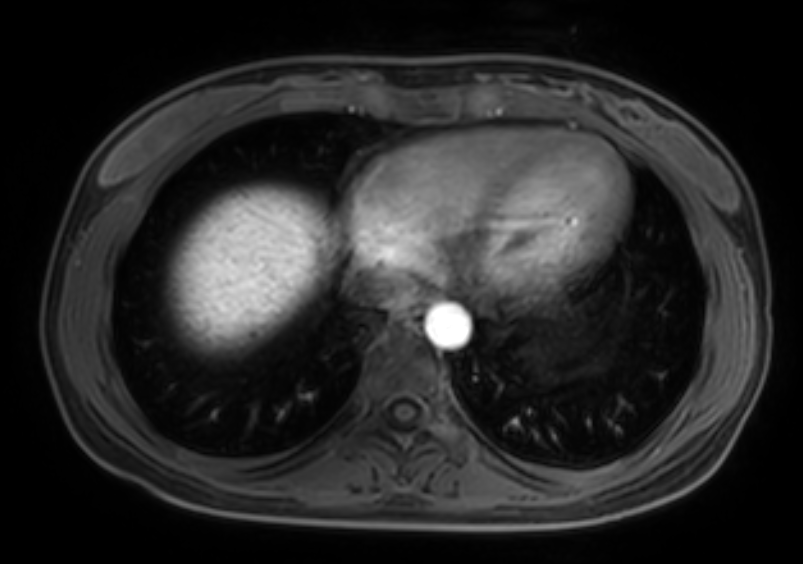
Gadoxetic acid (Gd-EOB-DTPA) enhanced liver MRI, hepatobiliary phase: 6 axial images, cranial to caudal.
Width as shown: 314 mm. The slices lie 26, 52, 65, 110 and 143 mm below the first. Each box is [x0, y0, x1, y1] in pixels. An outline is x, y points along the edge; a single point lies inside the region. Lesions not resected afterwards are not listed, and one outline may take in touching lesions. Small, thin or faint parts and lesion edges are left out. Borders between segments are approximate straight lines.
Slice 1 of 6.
Shows Couinaud segments IV, VII and VIII.
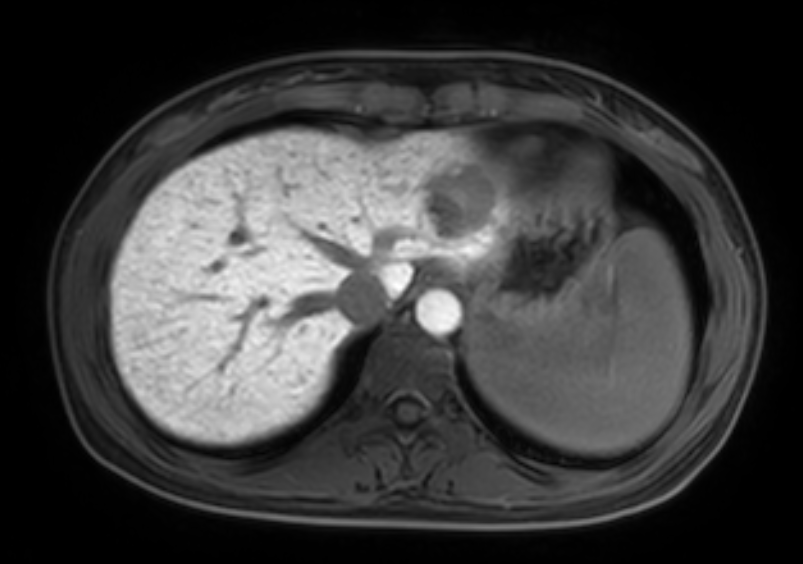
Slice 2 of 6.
Shows Couinaud segments I, II, IV, VII and VIII. Focal liver lesion at [423, 160, 500, 239], located in Couinaud segment II, 32 mm across on this slice, darker than the surrounding parenchyma.
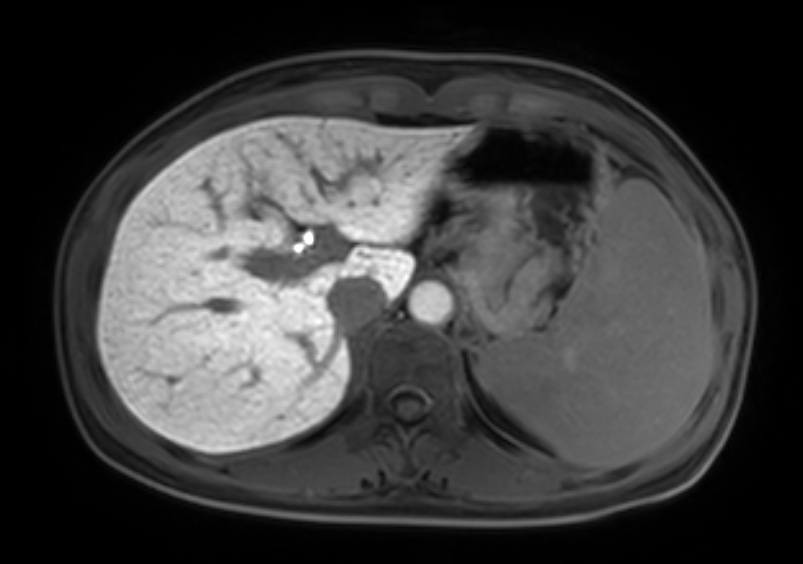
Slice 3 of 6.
Shows Couinaud segments I, III, IV, VII and VIII.
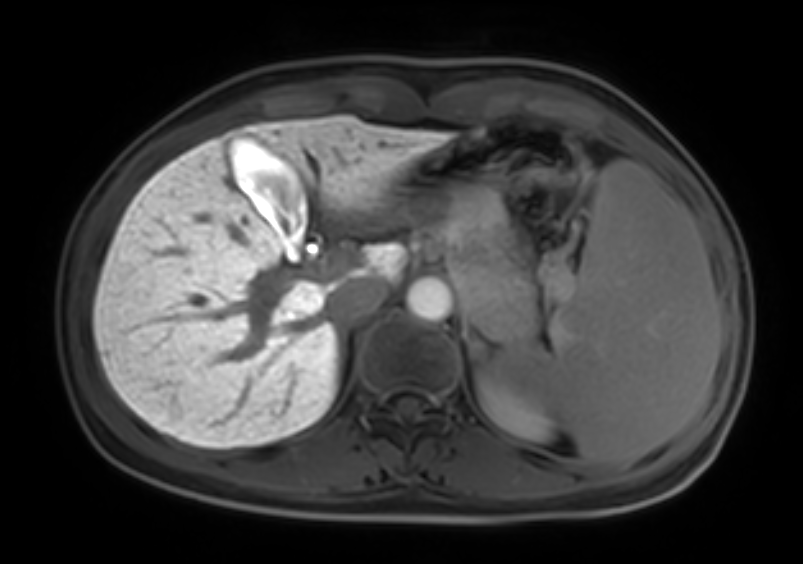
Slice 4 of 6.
Shows Couinaud segments I, III, IV, V and VI.
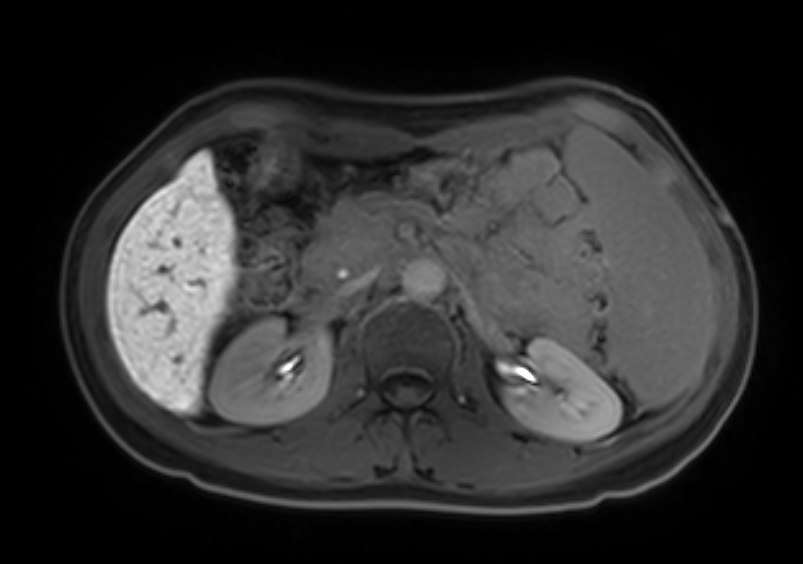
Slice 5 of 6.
Shows Couinaud segments V and VI.
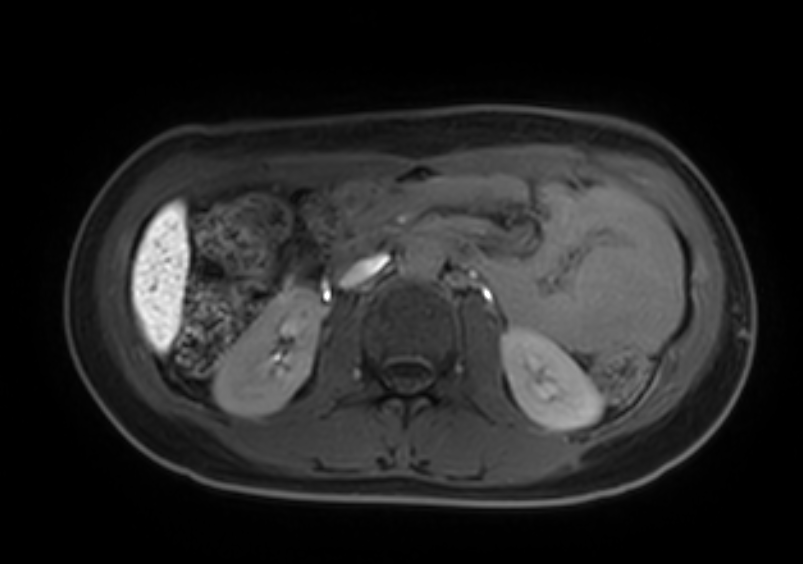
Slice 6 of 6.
Shows the liver.
Overall: focal liver lesion in Couinaud segment II, up to 32 mm across; later resected. Pathology result on record: hepatocellular carcinoma. Pathology of the surrounding liver: fibrosis or cirrhosis.